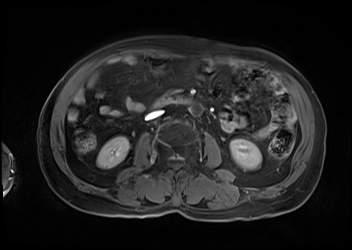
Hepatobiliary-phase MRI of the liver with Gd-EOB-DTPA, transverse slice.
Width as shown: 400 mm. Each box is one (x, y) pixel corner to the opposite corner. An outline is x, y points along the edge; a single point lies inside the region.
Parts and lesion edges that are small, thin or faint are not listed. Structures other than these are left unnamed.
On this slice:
- Right paraspinal muscle group (erector spinae): outline 143,176 153,177 158,180 170,178 172,192 165,197 163,202 153,201 145,196 137,198 140,203 122,200 118,194 119,190 122,187 133,187 135,182
- Left paraspinal muscle group (erector spinae): outline 197,177 207,177 218,183 236,187 239,191 238,200 235,203 221,207 210,206 208,203 209,199 204,196 196,202 189,202 187,195 182,189 182,184 186,179 194,180